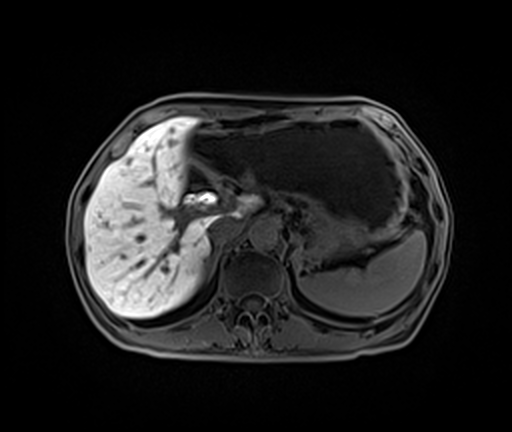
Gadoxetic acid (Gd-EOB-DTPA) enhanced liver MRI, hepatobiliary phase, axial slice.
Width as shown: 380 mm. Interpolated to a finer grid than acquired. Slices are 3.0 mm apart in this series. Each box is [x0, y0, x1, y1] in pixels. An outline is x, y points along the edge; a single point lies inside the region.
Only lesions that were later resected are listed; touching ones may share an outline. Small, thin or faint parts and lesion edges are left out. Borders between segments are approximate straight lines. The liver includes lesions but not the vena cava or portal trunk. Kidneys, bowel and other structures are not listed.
The liver is seen at [84, 116, 215, 315]. Spleen: outline 414,232 423,232 427,240 423,265 413,282 413,287 393,307 375,315 346,315 326,309 310,301 302,293 298,282 318,274 355,272 358,276 363,276 378,254 397,248.
No resected lesion lies on this slice.